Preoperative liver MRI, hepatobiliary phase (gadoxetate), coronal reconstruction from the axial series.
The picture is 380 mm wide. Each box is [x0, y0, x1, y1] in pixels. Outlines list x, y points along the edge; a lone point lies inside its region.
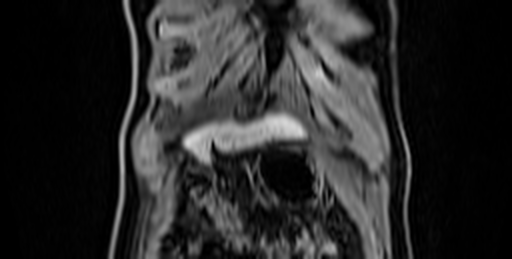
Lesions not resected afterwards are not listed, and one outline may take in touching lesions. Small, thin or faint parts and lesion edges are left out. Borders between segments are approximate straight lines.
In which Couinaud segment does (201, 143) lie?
Couinaud segment IV.
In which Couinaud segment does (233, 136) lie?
Couinaud segment III.
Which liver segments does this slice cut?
Couinaud segments III and IV.